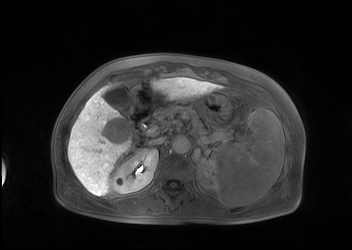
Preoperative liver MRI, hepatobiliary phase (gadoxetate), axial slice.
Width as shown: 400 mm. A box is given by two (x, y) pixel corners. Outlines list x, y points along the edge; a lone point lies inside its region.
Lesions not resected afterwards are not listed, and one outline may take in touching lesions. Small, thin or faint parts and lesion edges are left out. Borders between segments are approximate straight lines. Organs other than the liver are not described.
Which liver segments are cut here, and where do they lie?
Couinaud segment III lies at outline (177, 77) (199, 79) (219, 85) (219, 87) (210, 92) (188, 98) (171, 97) (165, 94) (157, 93) (152, 89) (153, 83) (157, 80). Couinaud segment V lies at outline (96, 94) (128, 120) (131, 127) (130, 142) (68, 153) (71, 129) (74, 126) (88, 99). Couinaud segment VI is seen at outline (126, 143) (130, 143) (129, 147) (117, 157) (108, 173) (107, 192) (104, 195) (97, 195) (89, 191) (75, 173) (70, 163) (68, 154). The lesion lies at outline (114, 117) (125, 118) (131, 127) (130, 136) (121, 144) (115, 144) (105, 139) (101, 134) (101, 130) (105, 122), lying in Couinaud segment V, 36 mm across on this slice, hypointense to the surrounding liver.